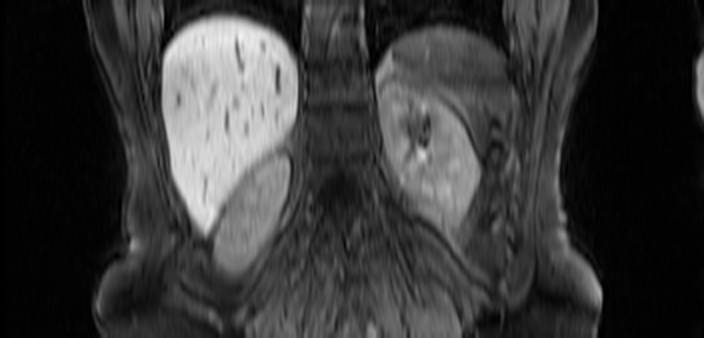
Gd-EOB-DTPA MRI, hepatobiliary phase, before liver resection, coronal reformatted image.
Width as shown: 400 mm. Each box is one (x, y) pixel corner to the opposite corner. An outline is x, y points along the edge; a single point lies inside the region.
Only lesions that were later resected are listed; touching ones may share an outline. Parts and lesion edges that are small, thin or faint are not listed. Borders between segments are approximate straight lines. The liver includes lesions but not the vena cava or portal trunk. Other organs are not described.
The liver is seen at (162, 21) to (299, 231). Spleen: (394, 32) to (501, 78).
No lesion that was later resected is cut by this slice.